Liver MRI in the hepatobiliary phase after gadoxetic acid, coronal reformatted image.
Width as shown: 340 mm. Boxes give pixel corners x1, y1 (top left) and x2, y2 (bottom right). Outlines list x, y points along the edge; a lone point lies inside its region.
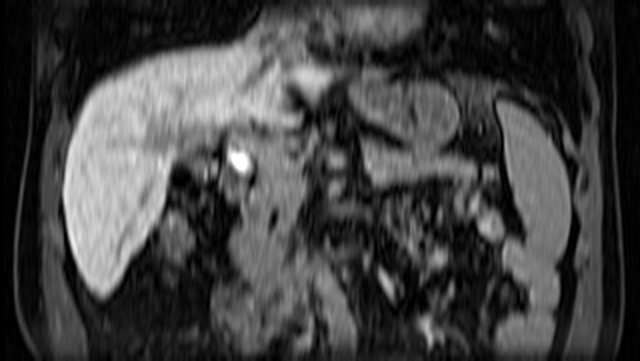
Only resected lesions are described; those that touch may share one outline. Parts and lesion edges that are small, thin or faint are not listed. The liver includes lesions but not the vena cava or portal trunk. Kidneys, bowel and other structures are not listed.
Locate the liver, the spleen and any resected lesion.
The liver is seen at outline 183,45 250,45 267,62 312,62 328,68 331,77 316,95 291,91 299,114 292,129 271,129 248,112 232,123 195,129 171,159 157,218 102,297 88,286 68,235 64,181 70,142 84,102 103,79. The spleen lies at outline 498,102 507,102 537,125 551,142 553,156 563,170 569,204 567,235 556,264 545,264 530,252 530,232 526,215 520,212 510,173 508,142.
No resected lesion lies on this slice.